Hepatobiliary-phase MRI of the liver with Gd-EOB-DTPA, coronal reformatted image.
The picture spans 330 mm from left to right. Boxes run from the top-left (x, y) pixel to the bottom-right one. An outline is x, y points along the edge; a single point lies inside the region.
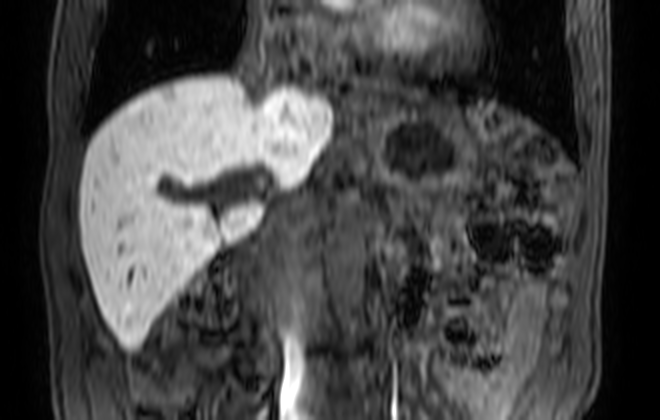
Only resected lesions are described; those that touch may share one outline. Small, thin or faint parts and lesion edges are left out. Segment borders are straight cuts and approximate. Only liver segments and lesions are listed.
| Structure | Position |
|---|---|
| segment I (caudate lobe) | (258, 88) to (331, 183) |
| segment V (right anterior section, inferior) | (80, 180) to (253, 347) |
| segment VIII (right anterior section, superior) | (82, 72) to (263, 179) |
| lesion | (164, 84) to (173, 99); lying in segment VIII; longest diameter 8 mm here |